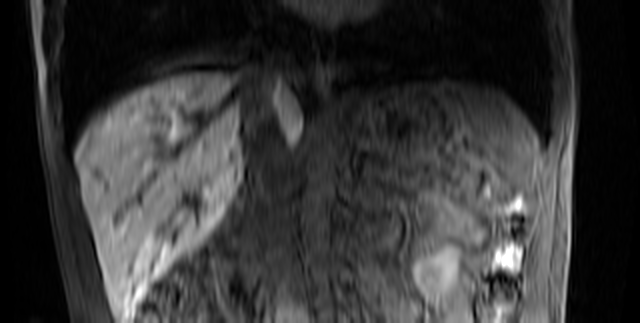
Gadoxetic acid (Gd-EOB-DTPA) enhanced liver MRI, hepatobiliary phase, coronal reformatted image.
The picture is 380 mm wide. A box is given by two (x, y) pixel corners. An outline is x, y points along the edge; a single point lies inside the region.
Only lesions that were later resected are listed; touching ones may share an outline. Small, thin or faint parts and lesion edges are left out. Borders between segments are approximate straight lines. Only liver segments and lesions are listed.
Couinaud segment I occupies outline (279, 86) (286, 86) (295, 97) (303, 117) (301, 134) (295, 145) (288, 145) (276, 114) (274, 92). Couinaud segment V occupies outline (78, 167) (241, 170) (229, 210) (221, 211) (219, 225) (192, 246) (186, 231) (176, 231) (182, 225) (180, 206) (162, 206) (160, 201) (155, 206) (146, 196) (118, 186) (82, 191). Couinaud segment VI occupies outline (89, 187) (118, 187) (146, 197) (155, 207) (181, 208) (175, 235) (191, 246) (181, 256) (165, 258) (129, 322) (118, 322) (110, 306) (96, 228) (82, 195). Couinaud segment VII is seen at outline (171, 76) (224, 76) (231, 82) (229, 99) (237, 110) (224, 120) (201, 120) (194, 110) (177, 110) (156, 84) (157, 81) (168, 81). Couinaud segment VIII: outline (155, 85) (177, 111) (194, 111) (201, 121) (224, 121) (237, 111) (237, 129) (231, 145) (241, 147) (241, 166) (77, 166) (76, 152) (90, 122) (133, 91).
No resected lesion lies on this slice.